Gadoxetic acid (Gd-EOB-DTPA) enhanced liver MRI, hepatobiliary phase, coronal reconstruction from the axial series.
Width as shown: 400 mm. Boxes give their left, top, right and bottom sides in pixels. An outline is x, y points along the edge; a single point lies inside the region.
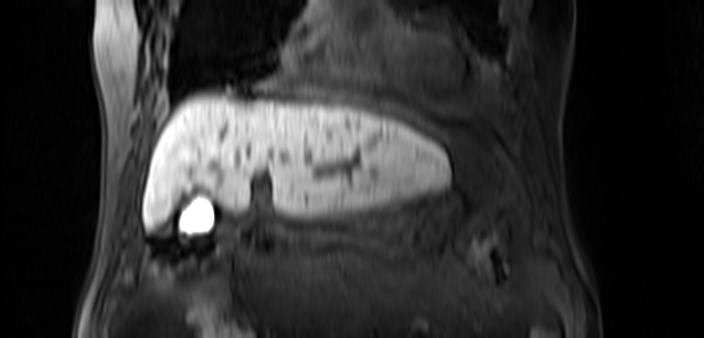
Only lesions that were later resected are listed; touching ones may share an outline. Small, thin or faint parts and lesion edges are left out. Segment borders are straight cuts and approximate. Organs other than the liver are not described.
Located structures:
- Segment II: outline (302, 106) (358, 106) (371, 116) (400, 121) (411, 132) (418, 132) (421, 137) (428, 137) (431, 143) (437, 143) (449, 168) (268, 168) (279, 158) (290, 157) (288, 143) (296, 141) (308, 114)
- Segment III: outline (267, 169) (449, 169) (451, 178) (444, 189) (431, 189) (429, 194) (405, 194) (402, 200) (395, 200) (382, 210) (369, 210) (366, 216) (336, 216) (334, 221) (289, 221) (287, 216) (276, 215) (272, 204) (272, 180)
- Segment IV: outline (193, 95) (220, 95) (229, 106) (301, 106) (307, 112) (299, 135) (287, 143) (289, 157) (251, 175) (253, 204) (246, 210) (223, 210) (210, 194) (186, 194) (188, 180) (178, 172) (188, 162) (182, 151) (182, 112)
- Segment V: outline (149, 179) (187, 180) (185, 199) (179, 202) (177, 209) (171, 212) (166, 221) (159, 221) (152, 231) (146, 230) (142, 215) (146, 180)
- Segment VIII: outline (184, 101) (185, 104) (181, 112) (183, 122) (183, 146) (181, 151) (187, 162) (184, 168) (177, 170) (181, 178) (151, 179) (150, 165) (160, 141) (160, 133) (164, 132) (170, 125) (172, 117) (184, 104)